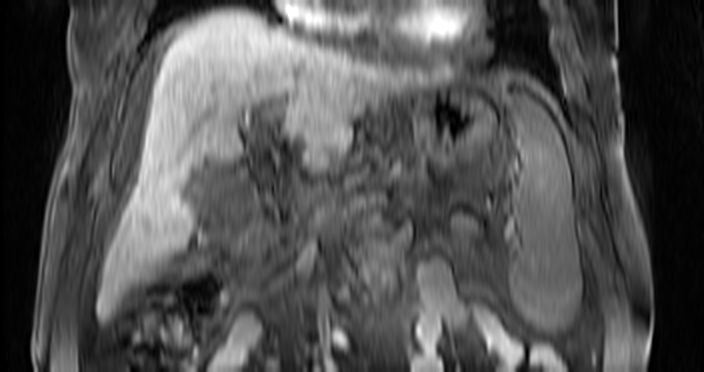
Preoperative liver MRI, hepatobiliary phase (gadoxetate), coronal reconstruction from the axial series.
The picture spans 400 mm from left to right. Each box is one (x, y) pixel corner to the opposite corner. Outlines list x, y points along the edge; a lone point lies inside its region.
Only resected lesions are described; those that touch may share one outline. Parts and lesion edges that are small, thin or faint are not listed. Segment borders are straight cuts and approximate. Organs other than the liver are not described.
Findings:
- Segment 1: (300, 122) to (353, 168)
- Segment 2: outline 307,46 335,47 349,58 406,70 409,76 453,79 411,86 388,104 365,104 365,114 352,121 283,121 272,111 298,85 310,56
- Segment 3: outline 284,122 321,122 321,126 311,127 306,139 288,138 286,133 280,132 280,129 284,126
- Segment 4: outline 251,11 283,35 310,41 305,47 309,56 278,109 239,117 241,149 233,161 215,162 202,149 198,123 206,111 198,100 218,65 230,62 230,47 238,45 238,18
- Segment 5: outline 153,110 205,111 197,123 203,161 197,164 199,172 189,175 183,193 191,210 191,236 178,255 171,255 146,278 123,290 113,303 111,318 98,324 102,268 140,172 146,123
- Segment 8: outline 205,6 251,7 237,18 239,27 233,30 237,45 229,47 229,62 217,65 207,91 199,94 199,109 151,110 164,53 186,18 202,12
- Focal liver lesion: (324, 140) to (337, 168); lying in segment 1; 18 mm across on this slice